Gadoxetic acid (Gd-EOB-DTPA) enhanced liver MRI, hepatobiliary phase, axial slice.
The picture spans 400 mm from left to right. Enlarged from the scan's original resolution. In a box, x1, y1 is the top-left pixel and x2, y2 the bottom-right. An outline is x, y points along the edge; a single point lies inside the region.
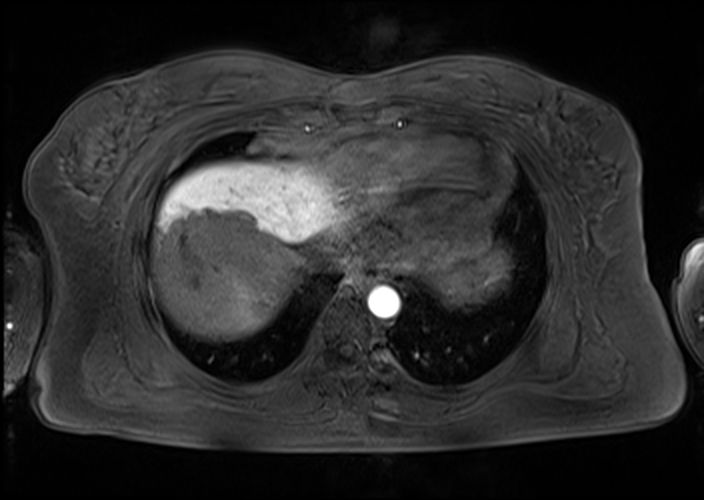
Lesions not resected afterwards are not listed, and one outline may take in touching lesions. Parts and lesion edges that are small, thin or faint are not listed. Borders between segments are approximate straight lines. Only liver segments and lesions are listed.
Located structures:
- Segment IV (left medial section): outline 230,162 295,166 323,176 333,198 329,225 304,235
- Segment VII (right posterior section, superior): x1=154 y1=224 x2=297 y2=333
- Segment VIII (right anterior section, superior): outline 228,162 305,237 288,243 158,223 162,200 182,176 198,168
- Focal liver lesion: x1=154 y1=208 x2=293 y2=333; in segment VII with extension into segment VIII; longest diameter 81 mm here; hypointense to the surrounding liver